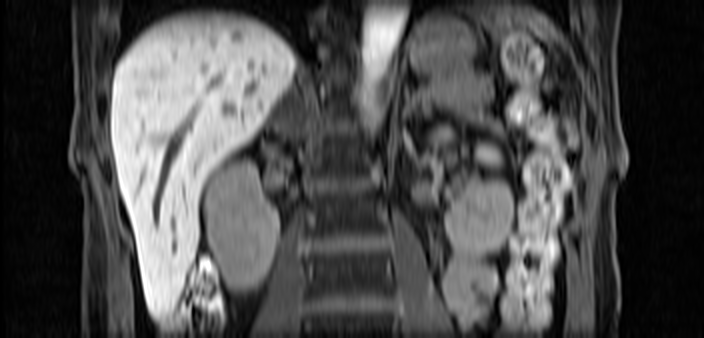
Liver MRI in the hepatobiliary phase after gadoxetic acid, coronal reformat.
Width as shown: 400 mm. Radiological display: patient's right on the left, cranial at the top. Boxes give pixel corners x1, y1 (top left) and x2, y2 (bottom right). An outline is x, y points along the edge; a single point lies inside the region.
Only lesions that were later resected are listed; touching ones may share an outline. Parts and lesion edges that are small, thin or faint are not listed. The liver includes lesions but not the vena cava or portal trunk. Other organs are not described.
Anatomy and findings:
- Liver: outline 180,11 229,11 258,21 265,32 283,38 297,61 283,98 263,112 267,120 203,180 201,236 185,270 177,310 164,321 153,321 112,151 112,85 132,43